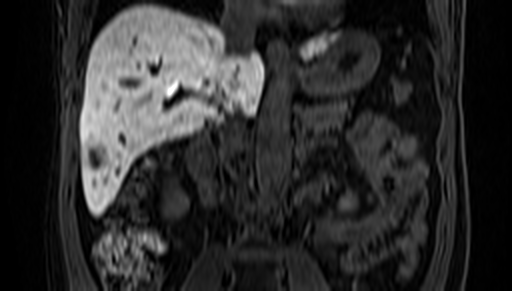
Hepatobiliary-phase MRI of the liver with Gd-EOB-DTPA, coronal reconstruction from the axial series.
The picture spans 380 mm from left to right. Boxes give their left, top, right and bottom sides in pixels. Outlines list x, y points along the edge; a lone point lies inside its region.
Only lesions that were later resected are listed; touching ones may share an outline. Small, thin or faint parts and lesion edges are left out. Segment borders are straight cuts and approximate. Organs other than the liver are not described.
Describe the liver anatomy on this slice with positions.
Segment I lies at left=218, top=53, right=263, bottom=116. Segment II is seen at left=302, top=36, right=333, bottom=56. Segment V lies at left=80, top=81, right=205, bottom=213. Segment VIII occupies left=86, top=0, right=223, bottom=80. The liver lesion is seen at left=86, top=146, right=107, bottom=169, in segment V, measuring 20 mm on this slice, hypointense relative to the liver.